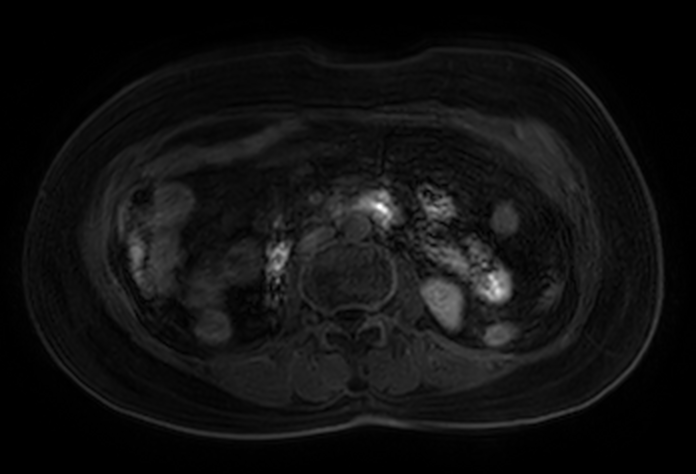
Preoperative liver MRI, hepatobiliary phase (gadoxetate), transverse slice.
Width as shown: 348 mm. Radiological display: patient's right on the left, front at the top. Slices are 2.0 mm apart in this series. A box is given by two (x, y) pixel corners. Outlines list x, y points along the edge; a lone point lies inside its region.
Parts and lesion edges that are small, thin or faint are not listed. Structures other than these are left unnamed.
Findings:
- Right paraspinal musculature: (224, 338)-(345, 401)
- Left paraspinal musculature: (368, 338)-(495, 393)